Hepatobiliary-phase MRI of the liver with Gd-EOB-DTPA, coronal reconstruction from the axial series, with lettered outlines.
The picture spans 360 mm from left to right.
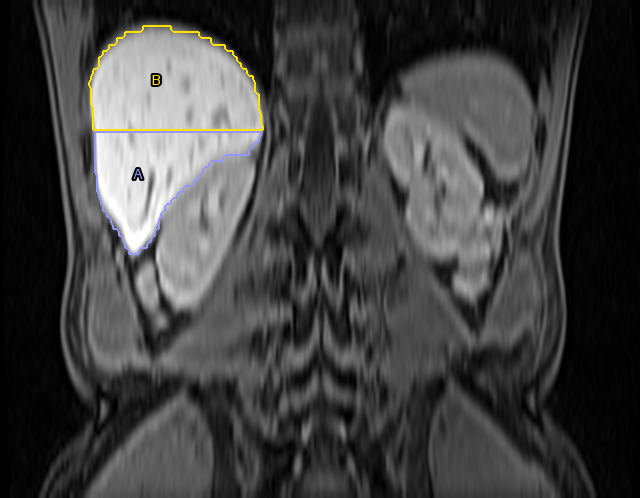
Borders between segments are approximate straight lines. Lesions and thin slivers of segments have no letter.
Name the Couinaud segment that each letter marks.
A: Couinaud segment VI
B: Couinaud segment VII